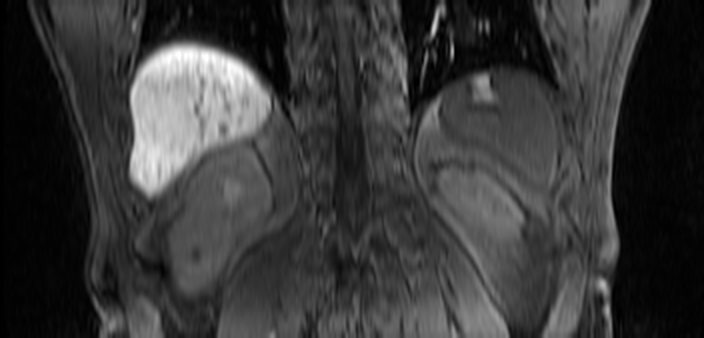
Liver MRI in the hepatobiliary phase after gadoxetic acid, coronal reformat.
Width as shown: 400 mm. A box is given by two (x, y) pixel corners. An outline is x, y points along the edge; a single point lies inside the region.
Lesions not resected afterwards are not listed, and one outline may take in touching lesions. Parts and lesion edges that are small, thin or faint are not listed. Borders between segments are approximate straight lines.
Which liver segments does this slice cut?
Segments VI and VII.
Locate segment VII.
Outline (179, 42) (192, 42) (195, 48) (213, 48) (215, 53) (226, 53) (229, 58) (244, 63) (269, 101) (265, 120) (134, 120) (130, 96) (136, 75) (155, 53) (160, 53) (162, 48) (176, 48).
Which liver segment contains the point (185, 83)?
Segment VII.
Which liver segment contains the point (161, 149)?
Segment VI.